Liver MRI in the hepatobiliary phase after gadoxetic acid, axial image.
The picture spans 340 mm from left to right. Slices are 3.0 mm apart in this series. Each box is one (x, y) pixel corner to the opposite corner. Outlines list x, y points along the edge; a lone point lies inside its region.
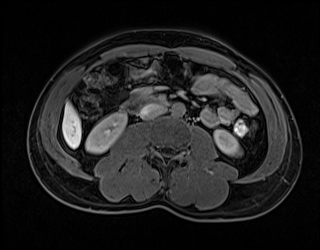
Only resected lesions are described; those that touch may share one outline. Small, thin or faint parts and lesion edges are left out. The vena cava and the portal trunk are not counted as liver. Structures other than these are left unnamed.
Located structures:
- Liver: outline 66,104 71,106 79,121 80,140 75,147 72,147 67,142 62,128